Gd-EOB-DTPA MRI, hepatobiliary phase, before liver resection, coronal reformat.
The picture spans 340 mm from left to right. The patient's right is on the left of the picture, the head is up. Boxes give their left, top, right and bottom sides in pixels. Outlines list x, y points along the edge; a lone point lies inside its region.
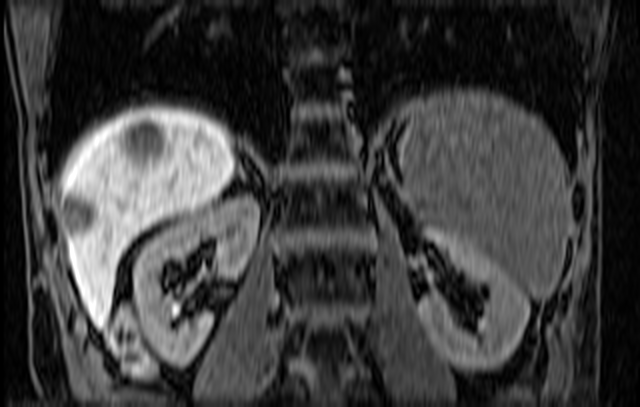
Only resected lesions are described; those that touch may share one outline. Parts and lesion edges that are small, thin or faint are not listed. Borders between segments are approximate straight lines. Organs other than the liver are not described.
Segment VI lies at outline (65, 169) (231, 170) (231, 179) (221, 187) (220, 197) (199, 202) (196, 208) (183, 208) (180, 214) (165, 214) (131, 238) (115, 267) (105, 326) (97, 327) (82, 298) (68, 238) (58, 219). Segment VII occupies outline (135, 107) (182, 107) (185, 113) (202, 113) (213, 124) (220, 124) (229, 142) (233, 168) (66, 168) (74, 162) (76, 148) (85, 136) (92, 136) (101, 124) (108, 124) (119, 113) (132, 113). Hepatic lesion 1 lies at outline (65, 192) (84, 192) (99, 204) (99, 224) (91, 227) (90, 236) (68, 235) (58, 213), in segment VI, measuring 27 mm on this slice, hypointense to the surrounding liver. Hepatic lesion 2 is seen at outline (137, 119) (154, 119) (165, 131) (167, 145) (173, 148) (172, 152) (163, 154) (163, 162) (156, 169) (149, 169) (146, 174) (135, 174) (129, 169) (128, 159) (120, 151) (122, 137) (128, 134) (126, 125) (134, 124), in segment VII, 31 mm across on this slice, hypointense relative to the liver.